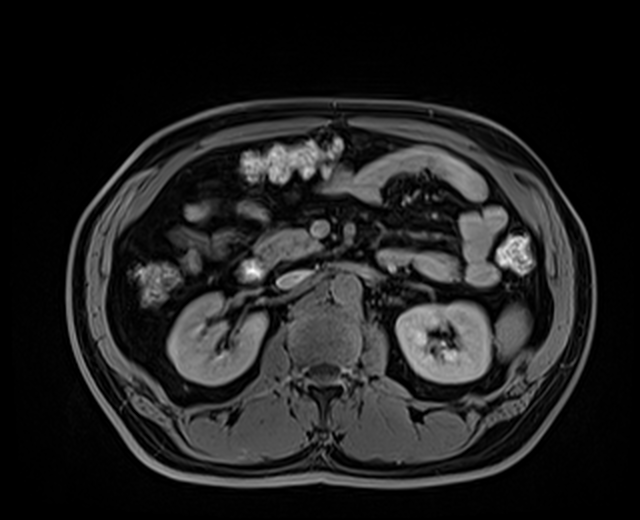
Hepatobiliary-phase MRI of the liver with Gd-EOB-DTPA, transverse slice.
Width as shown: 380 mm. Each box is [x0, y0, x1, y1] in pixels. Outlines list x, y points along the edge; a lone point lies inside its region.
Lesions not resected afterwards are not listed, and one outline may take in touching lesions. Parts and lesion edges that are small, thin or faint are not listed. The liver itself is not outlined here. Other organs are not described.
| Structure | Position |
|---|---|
| spleen | outline 512,308 521,312 525,322 525,331 515,351 509,355 504,355 498,349 498,326 502,318 508,313 508,310 |
| right paraspinal muscle group (erector spinae) | outline 270,392 295,394 313,404 315,423 307,434 307,443 299,451 283,457 228,459 198,447 186,437 186,424 192,418 205,416 215,420 220,414 227,414 225,425 231,428 248,402 |
| left paraspinal muscle group (erector spinae) | outline 366,390 375,390 403,402 414,424 423,422 424,416 432,412 459,416 467,424 467,437 457,447 433,457 356,457 340,445 342,436 334,429 332,406 336,400 359,400 |